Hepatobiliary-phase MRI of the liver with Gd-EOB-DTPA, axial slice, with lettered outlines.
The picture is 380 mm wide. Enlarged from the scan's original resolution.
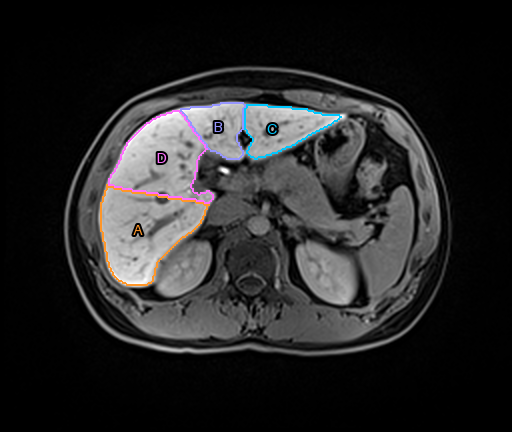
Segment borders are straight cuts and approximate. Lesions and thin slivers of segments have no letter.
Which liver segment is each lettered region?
A: segment VI
B: segment IV
C: segment III
D: segment V